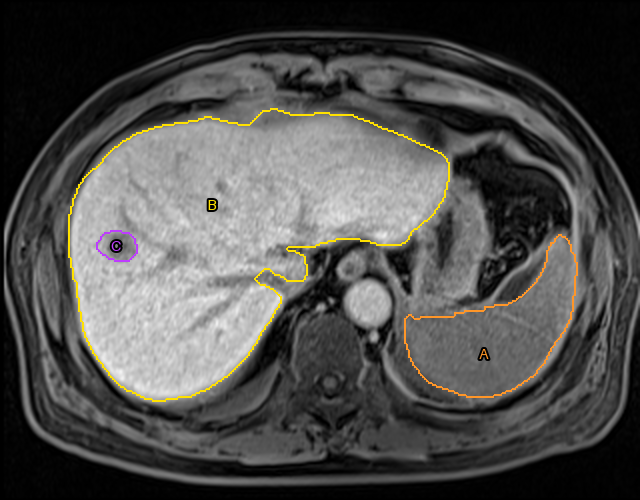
Preoperative liver MRI, hepatobiliary phase (gadoxetate), axial image, with lettered outlines.
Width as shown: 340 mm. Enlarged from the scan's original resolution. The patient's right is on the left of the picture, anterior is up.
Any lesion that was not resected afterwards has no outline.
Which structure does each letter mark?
A: spleen
B: liver
C: liver lesion (later resected)